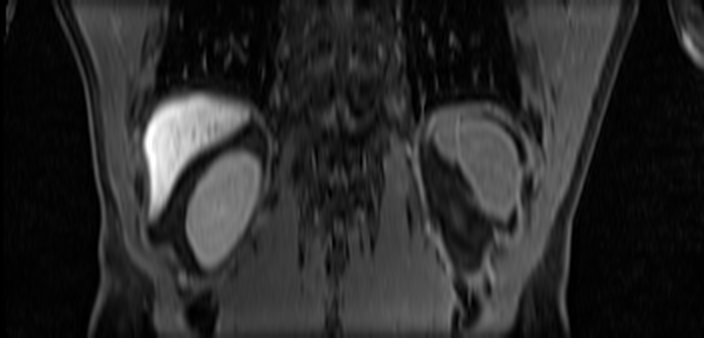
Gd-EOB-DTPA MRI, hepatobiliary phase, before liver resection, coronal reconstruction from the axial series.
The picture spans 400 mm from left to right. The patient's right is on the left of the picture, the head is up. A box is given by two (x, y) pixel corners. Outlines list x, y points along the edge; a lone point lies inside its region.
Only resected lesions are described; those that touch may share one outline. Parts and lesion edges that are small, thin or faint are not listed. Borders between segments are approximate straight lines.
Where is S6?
Outline (143, 137) (225, 138) (224, 142) (216, 142) (214, 147) (197, 152) (190, 163) (183, 165) (179, 178) (173, 180) (167, 204) (151, 220) (152, 186).
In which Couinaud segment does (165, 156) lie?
S6.
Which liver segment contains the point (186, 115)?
S7.
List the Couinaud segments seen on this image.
S6 and S7.